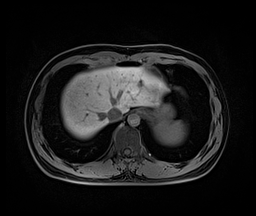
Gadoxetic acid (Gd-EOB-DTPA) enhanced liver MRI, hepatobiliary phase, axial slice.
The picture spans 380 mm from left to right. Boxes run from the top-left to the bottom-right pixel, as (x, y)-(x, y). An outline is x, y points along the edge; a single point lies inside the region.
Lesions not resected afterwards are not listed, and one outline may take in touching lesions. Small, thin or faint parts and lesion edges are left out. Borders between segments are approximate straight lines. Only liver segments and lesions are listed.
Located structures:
- Segment I: outline (119, 103) (124, 104) (126, 106) (127, 106) (129, 108) (128, 110) (123, 113) (121, 112) (121, 111) (116, 107) (116, 105)
- Segment II: outline (118, 67) (141, 67) (152, 75) (160, 79) (164, 83) (167, 90) (160, 97) (158, 104) (151, 106) (137, 105) (129, 107) (124, 103) (120, 102) (121, 91)
- Segment IV: outline (110, 67) (117, 67) (118, 71) (120, 95) (119, 102) (116, 104) (112, 101) (101, 86) (89, 72)
- Segment VII: outline (63, 113) (99, 114) (101, 118) (106, 118) (108, 121) (106, 124) (102, 126) (90, 136) (79, 137) (73, 134) (65, 125)
- Segment VIII: outline (85, 72) (88, 72) (92, 76) (114, 105) (106, 112) (102, 113) (62, 112) (61, 101) (65, 87) (76, 75)
- Focal liver lesion: (137, 80)-(143, 86); in segment II; longest diameter 12 mm here; hypointense relative to the liver